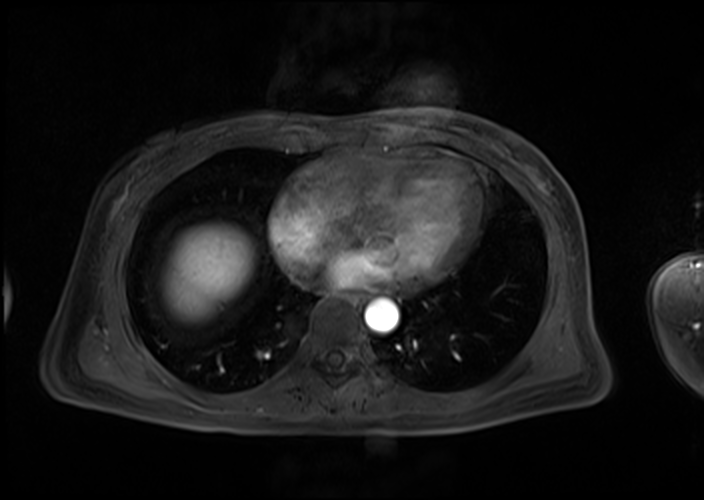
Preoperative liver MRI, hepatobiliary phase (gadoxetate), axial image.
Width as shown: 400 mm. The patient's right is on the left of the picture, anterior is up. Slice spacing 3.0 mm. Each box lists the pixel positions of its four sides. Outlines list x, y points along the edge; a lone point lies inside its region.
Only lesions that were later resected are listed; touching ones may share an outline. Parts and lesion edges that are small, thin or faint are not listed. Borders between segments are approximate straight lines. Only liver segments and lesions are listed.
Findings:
- Couinaud segment VII: outline (240, 290) (235, 299) (222, 309) (213, 321) (205, 325) (182, 325) (172, 319) (166, 309) (166, 306)
- Couinaud segment VIII: outline (204, 226) (229, 228) (247, 242) (251, 254) (247, 283) (239, 291) (164, 305) (162, 276) (172, 248) (186, 232)